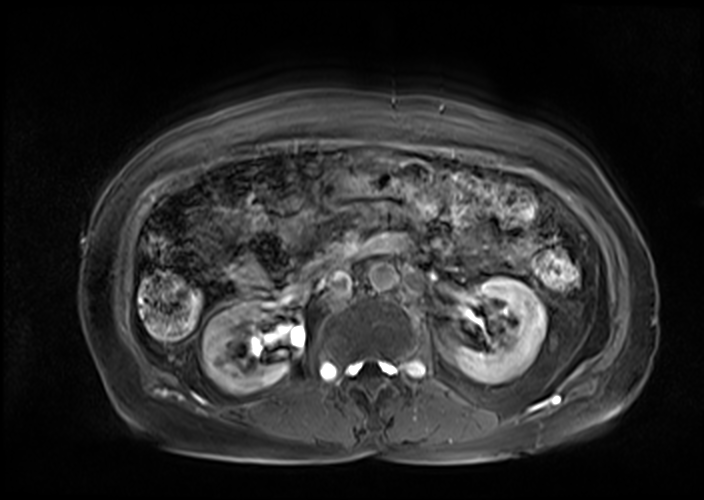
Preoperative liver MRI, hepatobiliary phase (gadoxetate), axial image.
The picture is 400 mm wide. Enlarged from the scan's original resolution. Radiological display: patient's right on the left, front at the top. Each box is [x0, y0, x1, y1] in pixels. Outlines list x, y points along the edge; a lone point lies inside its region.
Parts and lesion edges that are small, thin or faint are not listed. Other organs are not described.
{"right paraspinal muscle group": "outline 308,390 323,392 338,406 353,400 361,408 363,423 355,430 355,441 351,445 323,439 308,441 280,437 256,427 248,419 248,408 281,400 284,394", "left paraspinal muscle group": "(433, 417)"}